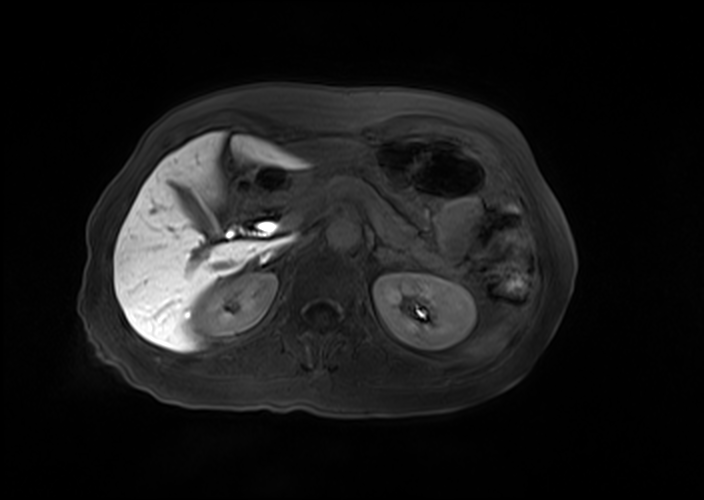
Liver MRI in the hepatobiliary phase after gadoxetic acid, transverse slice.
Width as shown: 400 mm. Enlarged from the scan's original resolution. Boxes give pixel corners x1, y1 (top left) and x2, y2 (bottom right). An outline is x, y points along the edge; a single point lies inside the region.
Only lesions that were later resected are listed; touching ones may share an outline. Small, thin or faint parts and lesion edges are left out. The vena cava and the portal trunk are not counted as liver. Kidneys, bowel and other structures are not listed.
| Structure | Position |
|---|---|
| liver | outline 208,132 223,134 217,167 197,183 179,173 169,174 173,181 163,180 205,247 228,240 271,242 290,234 295,239 256,253 241,269 218,275 200,291 185,308 197,347 172,351 140,335 122,311 114,287 114,250 144,182 162,158 and outline 234,136 251,136 252,138 261,138 262,140 269,142 276,150 281,150 286,154 291,154 292,156 307,162 311,167 288,169 287,167 280,167 279,165 272,165 271,163 262,163 261,161 248,159 243,155 238,155 232,149 232,138 |
| right back muscle group (paraspinal) | (265, 355) |
| left back muscle group (paraspinal) | (372, 363) |